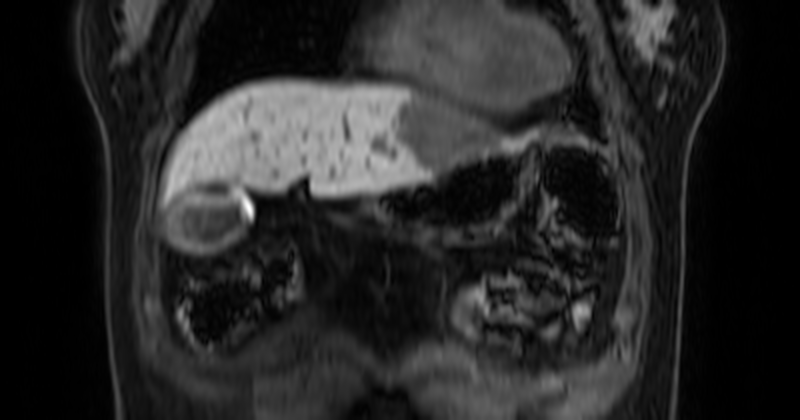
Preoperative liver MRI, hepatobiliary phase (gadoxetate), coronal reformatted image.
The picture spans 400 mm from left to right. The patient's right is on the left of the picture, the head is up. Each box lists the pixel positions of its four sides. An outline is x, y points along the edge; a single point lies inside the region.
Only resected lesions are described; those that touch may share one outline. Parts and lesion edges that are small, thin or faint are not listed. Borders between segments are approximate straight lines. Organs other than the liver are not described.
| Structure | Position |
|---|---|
| segment 2 | left=336, top=84, right=537, bottom=147 |
| segment 3 | left=310, top=148, right=525, bottom=195 |
| segment 4 | left=168, top=80, right=355, bottom=191 |
| focal liver lesion | left=394, top=92, right=511, bottom=171; in segment 2 with extension into segment 3; measuring 59 mm on this slice; hypointense relative to the liver |